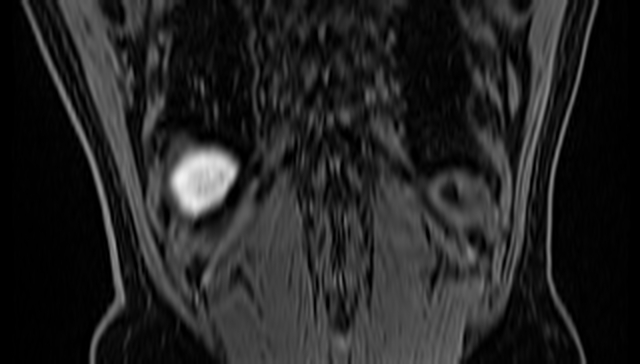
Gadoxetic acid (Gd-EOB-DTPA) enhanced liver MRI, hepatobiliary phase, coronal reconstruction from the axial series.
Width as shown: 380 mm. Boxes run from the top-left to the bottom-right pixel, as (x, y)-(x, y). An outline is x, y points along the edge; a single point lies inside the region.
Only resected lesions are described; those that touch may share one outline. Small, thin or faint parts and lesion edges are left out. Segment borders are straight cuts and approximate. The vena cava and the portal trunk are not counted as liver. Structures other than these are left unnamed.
Anatomy and findings:
- Liver: outline (197, 152) (218, 152) (233, 168) (233, 175) (218, 201) (203, 206) (200, 211) (187, 211) (174, 185) (174, 178) (182, 163)
This slice passes through no resected lesion.